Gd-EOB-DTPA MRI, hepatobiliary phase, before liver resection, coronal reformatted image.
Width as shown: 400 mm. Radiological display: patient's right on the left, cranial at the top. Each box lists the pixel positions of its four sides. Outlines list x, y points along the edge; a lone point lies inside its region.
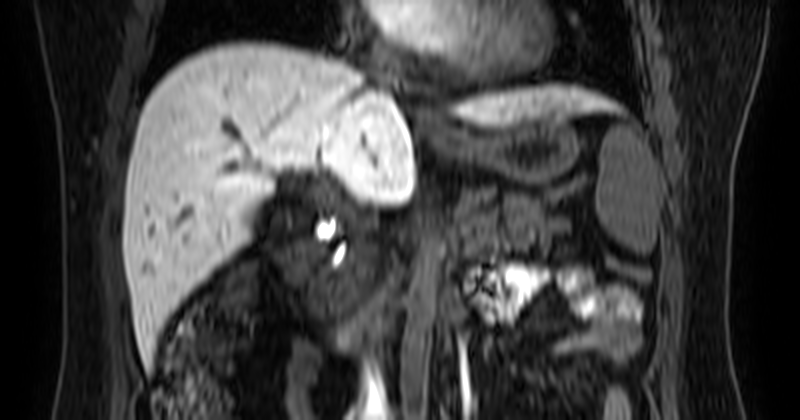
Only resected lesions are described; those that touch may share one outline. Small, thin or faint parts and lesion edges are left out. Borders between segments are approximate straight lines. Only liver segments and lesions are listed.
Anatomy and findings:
- Segment I: outline (366, 92) (390, 92) (397, 110) (407, 121) (413, 145) (413, 190) (404, 203) (359, 199) (332, 167) (358, 126)
- Segment II: outline (539, 84) (576, 84) (579, 88) (590, 88) (623, 110) (591, 111) (588, 115) (565, 115) (562, 119) (515, 119) (512, 123) (477, 123) (474, 119) (465, 119) (456, 110) (459, 104) (464, 104) (473, 96) (536, 88)
- Segment IV: outline (348, 68) (351, 72) (357, 73) (361, 81) (361, 86) (365, 92) (365, 98) (353, 134) (343, 145) (341, 150) (338, 151) (354, 106) (354, 93) (348, 74)
- Segment V: outline (130, 168) (255, 168) (257, 172) (266, 172) (271, 181) (267, 194) (245, 217) (249, 238) (217, 263) (165, 317) (155, 333) (149, 366) (136, 338) (122, 250)
- Segment VIII: outline (231, 40) (286, 44) (347, 68) (353, 106) (331, 167) (130, 167) (140, 117) (154, 89) (173, 68) (197, 52)
No lesion that was later resected is cut by this slice.